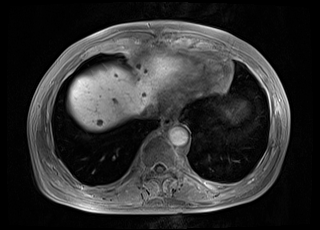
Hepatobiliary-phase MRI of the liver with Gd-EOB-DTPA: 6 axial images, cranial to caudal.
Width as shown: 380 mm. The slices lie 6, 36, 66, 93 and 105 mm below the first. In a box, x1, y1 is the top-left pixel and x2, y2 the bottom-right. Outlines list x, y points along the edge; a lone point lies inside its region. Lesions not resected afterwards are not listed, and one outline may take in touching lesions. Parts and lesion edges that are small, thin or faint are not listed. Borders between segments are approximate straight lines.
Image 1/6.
Seen here: segments II, IV, VII and VIII.
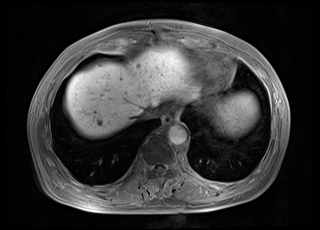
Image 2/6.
Seen here: segments II, IV, VII and VIII.
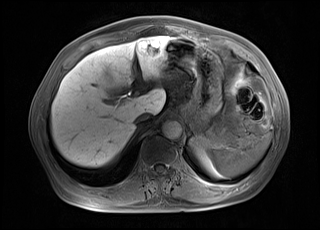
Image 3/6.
Seen here: segments I, III, IV, VII and VIII. Hepatic lesion at x1=138 y1=38 x2=160 y2=57, located in segment III, longest diameter 30 mm here.
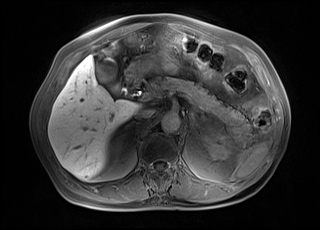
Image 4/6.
Seen here: segments V and VI.
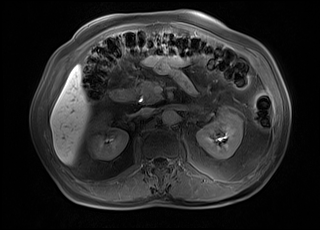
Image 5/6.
Seen here: segments V and VI.
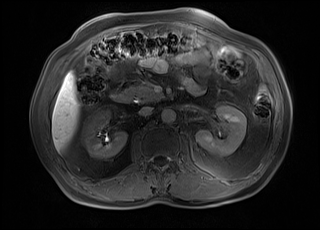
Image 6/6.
Seen here: the liver.
Overall: hepatic lesion in segment III, up to 31 mm across; later resected. Histology of the resected specimen: hepatocellular carcinoma.